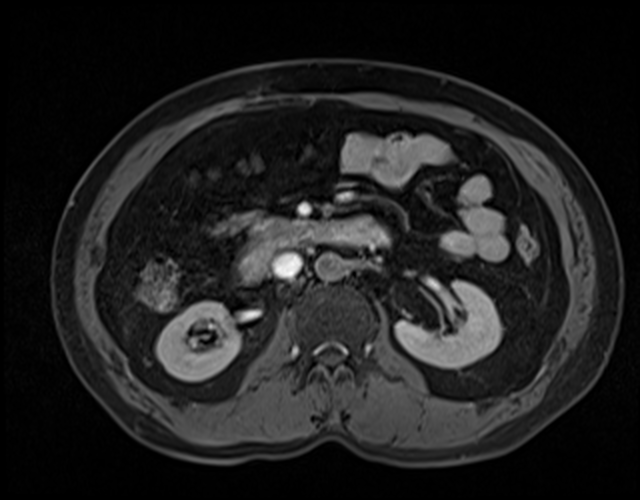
Liver MRI in the hepatobiliary phase after gadoxetic acid, transverse slice.
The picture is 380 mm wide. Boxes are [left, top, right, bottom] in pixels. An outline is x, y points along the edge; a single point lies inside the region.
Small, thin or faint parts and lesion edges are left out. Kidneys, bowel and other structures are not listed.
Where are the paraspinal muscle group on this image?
The right paraspinal muscle group is seen at [174, 370, 325, 443]. Left paraspinal muscle group: [334, 372, 481, 447].